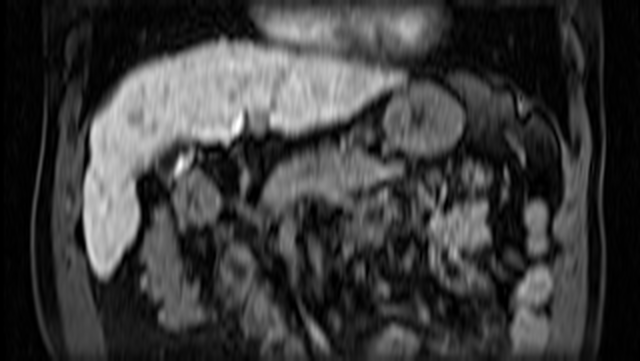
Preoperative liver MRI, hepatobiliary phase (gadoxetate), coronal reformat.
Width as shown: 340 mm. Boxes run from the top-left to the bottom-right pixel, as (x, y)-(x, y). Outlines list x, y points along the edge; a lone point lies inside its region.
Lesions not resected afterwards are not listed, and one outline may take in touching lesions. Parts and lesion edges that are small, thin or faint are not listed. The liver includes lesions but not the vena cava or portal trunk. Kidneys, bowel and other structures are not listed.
The liver lies at outline (195, 45) (260, 45) (263, 51) (295, 56) (338, 56) (365, 68) (392, 68) (403, 77) (347, 117) (311, 123) (308, 129) (277, 129) (268, 112) (255, 112) (226, 140) (197, 140) (194, 134) (171, 140) (137, 170) (135, 235) (109, 274) (99, 275) (84, 229) (94, 119) (135, 68). The lesion lies at outline (132, 102) (145, 102) (143, 108) (143, 117) (145, 122) (141, 125) (140, 129) (135, 129) (134, 125) (128, 122) (128, 108) (132, 105), longest diameter 16 mm here, hypointense relative to the liver.